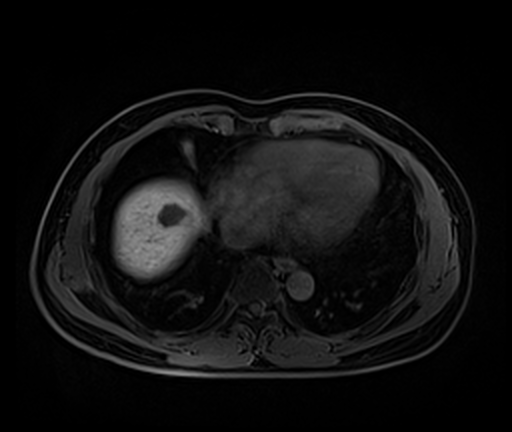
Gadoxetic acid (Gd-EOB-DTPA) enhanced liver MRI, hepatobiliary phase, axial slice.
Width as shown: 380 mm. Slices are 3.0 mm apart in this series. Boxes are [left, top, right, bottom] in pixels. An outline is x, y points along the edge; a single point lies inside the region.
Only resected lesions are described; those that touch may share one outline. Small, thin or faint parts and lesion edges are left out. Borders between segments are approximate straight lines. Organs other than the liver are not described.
Segment IV lies at (177, 197). Segment VII lies at (150, 267). Segment VIII lies at (143, 229). The hepatic lesion lies at [158, 206, 185, 227], located in segment VIII, extending into segment IV, measuring 21 mm on this slice, darker than the surrounding parenchyma.